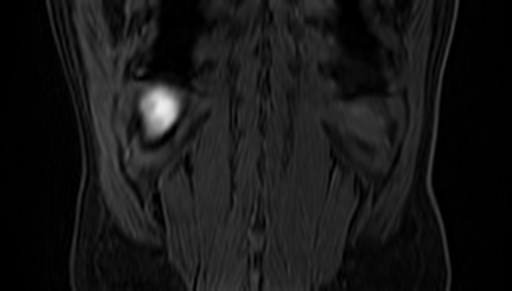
Gd-EOB-DTPA MRI, hepatobiliary phase, before liver resection, coronal reformat.
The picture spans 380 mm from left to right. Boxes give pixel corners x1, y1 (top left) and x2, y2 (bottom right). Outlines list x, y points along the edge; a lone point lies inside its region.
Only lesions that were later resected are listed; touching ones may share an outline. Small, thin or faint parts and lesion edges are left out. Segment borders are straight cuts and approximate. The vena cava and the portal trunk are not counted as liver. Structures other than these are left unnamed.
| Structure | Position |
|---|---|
| liver | x1=148 y1=93 x2=175 y2=128 |
| spleen | x1=352 y1=110 x2=373 y2=136 |
No lesion that was later resected is cut by this slice.